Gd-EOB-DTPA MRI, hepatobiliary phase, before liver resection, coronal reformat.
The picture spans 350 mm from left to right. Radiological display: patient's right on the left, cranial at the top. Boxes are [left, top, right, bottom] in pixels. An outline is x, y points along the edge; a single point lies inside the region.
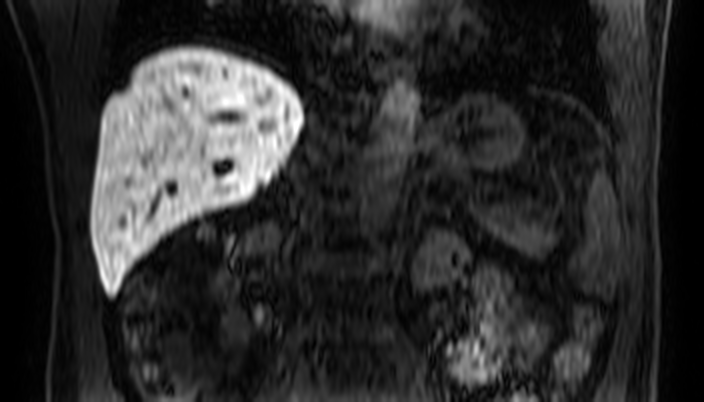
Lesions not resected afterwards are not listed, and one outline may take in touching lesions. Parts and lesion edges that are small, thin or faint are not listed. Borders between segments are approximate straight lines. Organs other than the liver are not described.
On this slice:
- Segment V: [92, 133, 209, 285]
- Segment VI: outline 115,132 297,135 275,165 269,183 253,194 252,204 207,208 204,216 193,216 190,220 190,161 208,161 210,157 197,148 189,148 187,136 115,136
- Segment VII: [116, 48, 301, 132]
- Segment VIII: outline 114,97 117,101 117,111 119,113 117,117 117,127 114,132 102,132 102,117 110,101 112,101
This slice passes through no resected lesion.